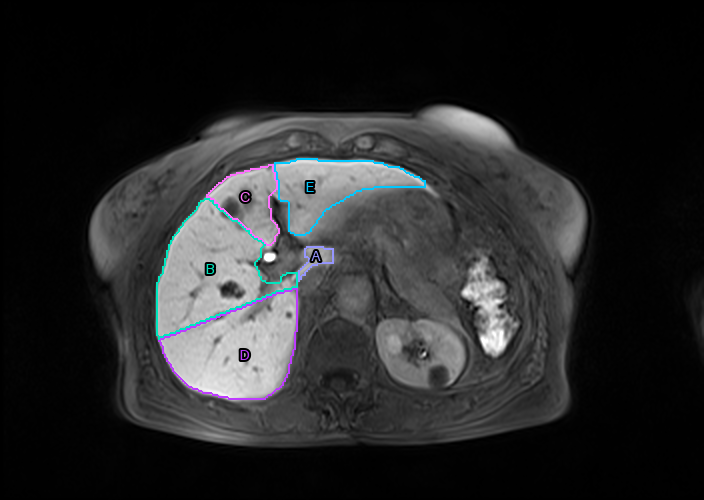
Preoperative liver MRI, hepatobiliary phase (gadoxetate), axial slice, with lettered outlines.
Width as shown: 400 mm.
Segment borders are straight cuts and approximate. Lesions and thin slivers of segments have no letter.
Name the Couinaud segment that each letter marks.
A: segment I
B: segment V
C: segment IV
D: segment VI
E: segment III